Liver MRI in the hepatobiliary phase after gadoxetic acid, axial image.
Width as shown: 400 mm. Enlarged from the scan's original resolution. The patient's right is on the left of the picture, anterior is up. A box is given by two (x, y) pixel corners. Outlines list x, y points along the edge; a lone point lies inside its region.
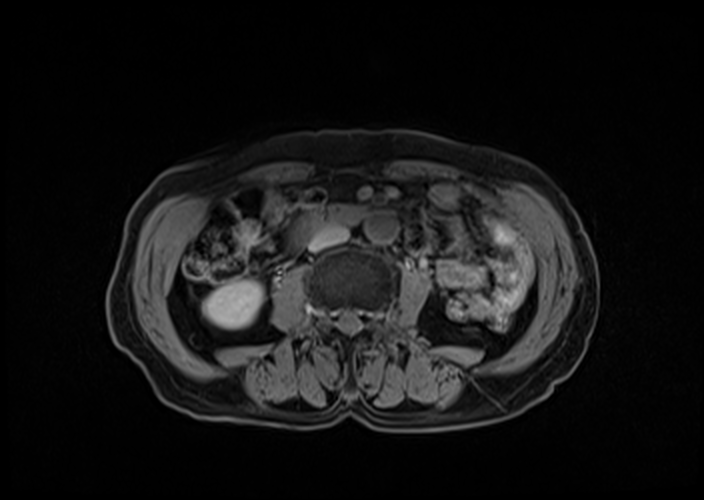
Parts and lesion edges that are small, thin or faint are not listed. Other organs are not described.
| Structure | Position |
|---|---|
| right paraspinal muscle group | (246, 338)-(337, 407) |
| left paraspinal muscle group | (364, 346)-(461, 407) |